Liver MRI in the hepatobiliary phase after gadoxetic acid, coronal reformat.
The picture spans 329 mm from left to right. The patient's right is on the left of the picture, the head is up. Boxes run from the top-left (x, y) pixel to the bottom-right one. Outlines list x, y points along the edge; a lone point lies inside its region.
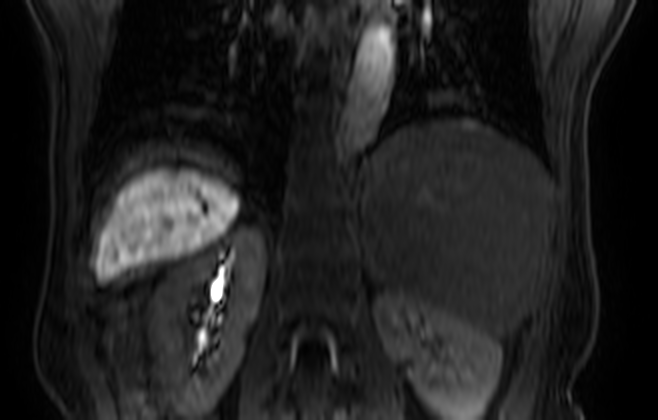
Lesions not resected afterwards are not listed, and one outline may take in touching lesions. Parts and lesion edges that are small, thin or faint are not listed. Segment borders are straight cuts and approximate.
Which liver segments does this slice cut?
S6 and S7.
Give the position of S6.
Outline 126,184 227,184 237,193 235,226 227,227 196,255 157,255 148,267 129,267 118,279 103,283 96,274 100,225 120,202 116,197.
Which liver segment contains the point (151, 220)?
S6.
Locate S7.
Outline 141,168 202,168 209,176 212,176 215,180 230,180 231,182 230,183 125,183 124,182 125,180 132,180 136,173.